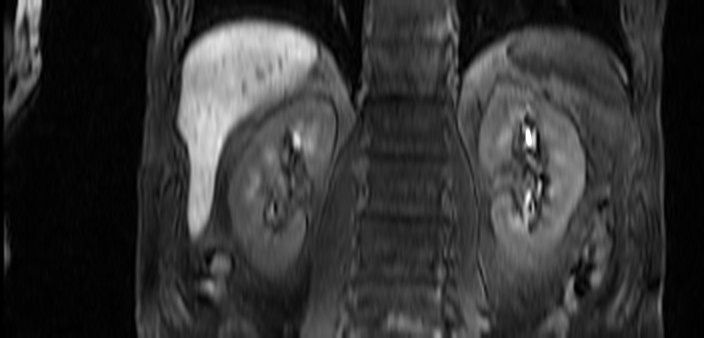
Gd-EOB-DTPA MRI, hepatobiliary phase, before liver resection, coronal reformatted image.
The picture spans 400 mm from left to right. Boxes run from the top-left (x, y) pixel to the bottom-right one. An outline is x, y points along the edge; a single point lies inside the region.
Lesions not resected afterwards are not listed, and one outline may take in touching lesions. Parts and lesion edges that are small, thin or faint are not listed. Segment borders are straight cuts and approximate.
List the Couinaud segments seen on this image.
S6 and S7.
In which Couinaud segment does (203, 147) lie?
S6.
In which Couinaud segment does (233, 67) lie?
S7.